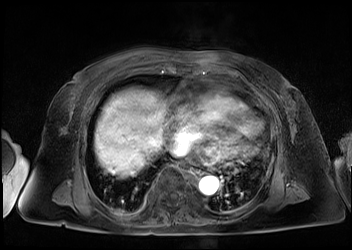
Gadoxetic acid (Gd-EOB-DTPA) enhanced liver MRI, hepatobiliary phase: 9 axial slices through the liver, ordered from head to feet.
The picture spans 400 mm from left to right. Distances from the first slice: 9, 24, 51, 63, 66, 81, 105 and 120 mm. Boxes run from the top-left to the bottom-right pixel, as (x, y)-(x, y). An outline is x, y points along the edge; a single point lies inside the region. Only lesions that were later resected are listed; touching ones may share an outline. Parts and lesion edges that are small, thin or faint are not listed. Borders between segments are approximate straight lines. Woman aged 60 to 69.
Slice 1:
Shows segments IV, VII and VIII.
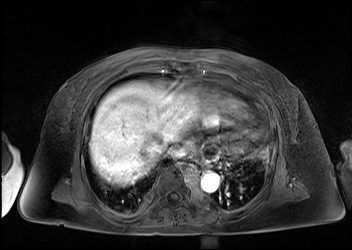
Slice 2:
Shows segments II, IV, VII and VIII.
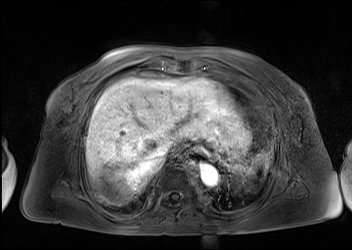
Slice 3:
Shows segments I, II, IV, VII and VIII. Liver lesion at (94, 163)-(131, 203), in segment VII, 50 mm across on this slice, hypointense to the surrounding liver.
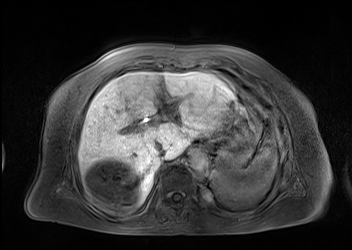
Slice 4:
Shows segments I, III, IV, VII and VIII. Liver lesion at (84, 159)-(140, 213), in segment VII, measuring 69 mm on this slice, hypointense relative to the liver.
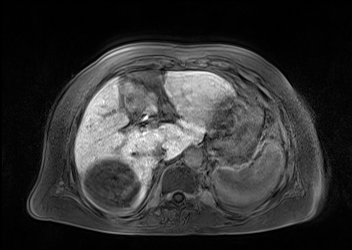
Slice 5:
Shows segments I, III, IV, V and VI. Liver lesion at (82, 158)-(141, 212), lying in segment VI, measuring 70 mm on this slice, darker than the surrounding parenchyma.
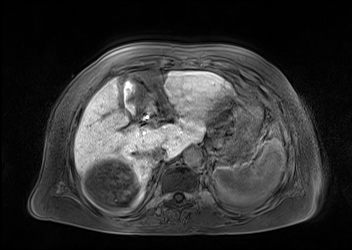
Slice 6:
Shows segments I, III, IV, V and VI. Liver lesion at (82, 159)-(139, 213), located in segment VI, 69 mm across on this slice, hypointense to the surrounding liver.
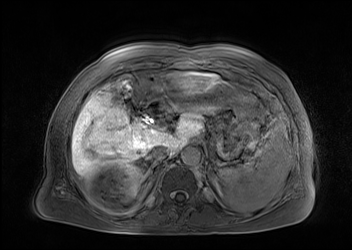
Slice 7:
Shows segments I, III, V and VI. Liver lesion at (85, 163)-(138, 210), located in segment VI, measuring 62 mm on this slice, hypointense relative to the liver.
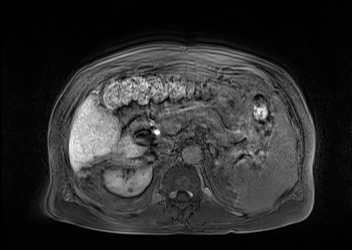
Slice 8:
Shows segments V and VI.
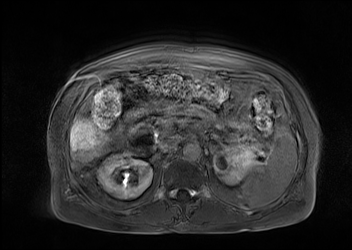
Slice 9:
Shows the liver.
Impression: liver lesion in segments VI and VII, up to 70 mm across; later resected. Pathology after resection: hepatocellular carcinoma following transcatheter arterial chemoembolization treatment. Non-tumoral liver on pathology: fibrosis or cirrhosis.